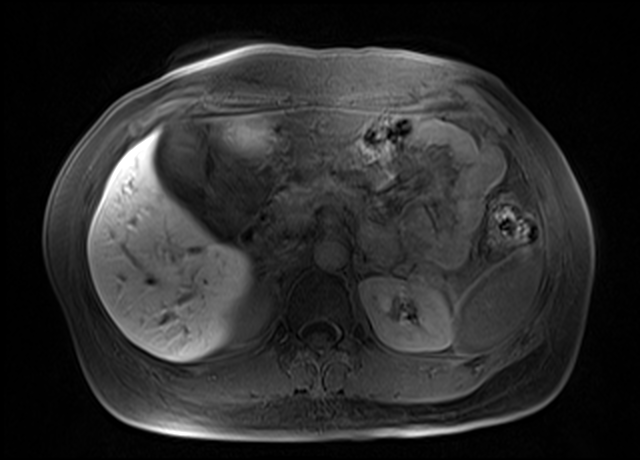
Gd-EOB-DTPA MRI, hepatobiliary phase, before liver resection, axial slice.
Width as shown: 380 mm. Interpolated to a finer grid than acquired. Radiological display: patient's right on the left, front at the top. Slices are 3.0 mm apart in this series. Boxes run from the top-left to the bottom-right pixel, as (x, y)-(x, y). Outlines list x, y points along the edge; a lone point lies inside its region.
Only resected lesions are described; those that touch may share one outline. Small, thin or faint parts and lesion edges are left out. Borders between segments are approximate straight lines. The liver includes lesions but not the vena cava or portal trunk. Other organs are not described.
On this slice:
- Liver: outline (148, 138) (153, 138) (151, 167) (161, 191) (187, 212) (218, 246) (239, 254) (243, 260) (245, 285) (231, 306) (223, 341) (207, 353) (187, 361) (154, 355) (134, 343) (104, 307) (90, 271) (88, 232) (106, 184) (120, 160)
- Spleen: outline (534, 244) (543, 250) (543, 279) (519, 329) (483, 353) (464, 349) (458, 339) (464, 304) (484, 280)
- Right paraspinal muscle group: outline (268, 354) (273, 354) (277, 358) (277, 365) (282, 372) (289, 372) (292, 368) (301, 368) (309, 372) (313, 376) (309, 391) (294, 387) (289, 395) (259, 401) (222, 399) (200, 393) (174, 379) (213, 378)
- Left paraspinal muscle group: outline (368, 354) (385, 356) (388, 362) (407, 362) (428, 374) (469, 370) (471, 375) (439, 395) (413, 399) (388, 399) (377, 391) (364, 395) (352, 393) (347, 387) (339, 391) (326, 387) (326, 372) (332, 366) (359, 372)